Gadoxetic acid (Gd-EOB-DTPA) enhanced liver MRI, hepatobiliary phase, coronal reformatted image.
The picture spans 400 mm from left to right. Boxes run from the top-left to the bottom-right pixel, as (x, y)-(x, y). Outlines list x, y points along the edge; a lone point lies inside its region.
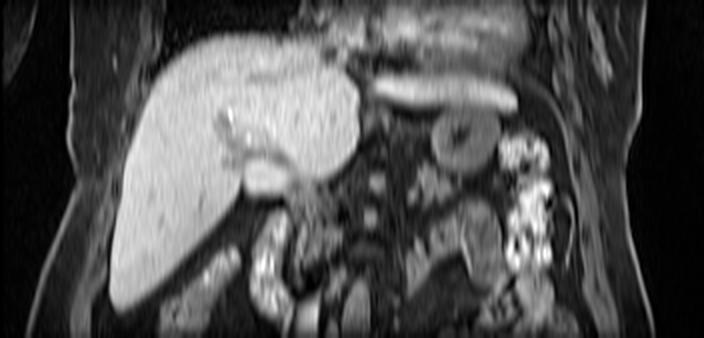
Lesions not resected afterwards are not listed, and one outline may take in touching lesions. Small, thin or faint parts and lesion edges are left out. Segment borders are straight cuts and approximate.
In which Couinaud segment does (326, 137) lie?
Couinaud segment I.
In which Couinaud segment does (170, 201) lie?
Couinaud segment V.
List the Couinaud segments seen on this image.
Couinaud segments I, II, IV, V and VIII.